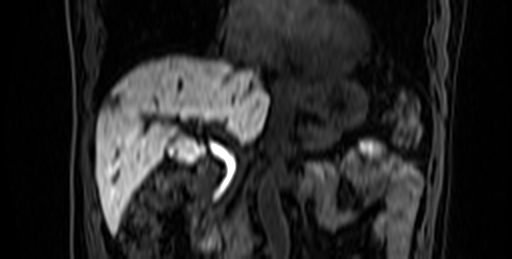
Gd-EOB-DTPA MRI, hepatobiliary phase, before liver resection, coronal reformat.
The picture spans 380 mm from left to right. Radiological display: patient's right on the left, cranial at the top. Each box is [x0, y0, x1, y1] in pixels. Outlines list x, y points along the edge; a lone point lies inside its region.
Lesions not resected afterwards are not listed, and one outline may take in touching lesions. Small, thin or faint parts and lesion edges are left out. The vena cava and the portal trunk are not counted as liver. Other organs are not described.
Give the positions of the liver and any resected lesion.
The liver is seen at outline 154,57 221,61 231,73 249,69 267,94 267,112 261,132 252,141 239,141 220,116 209,120 202,116 180,120 177,116 171,124 177,126 179,136 169,138 161,160 131,191 113,234 104,217 96,176 98,118 104,98 112,95 118,82 136,65. The focal liver lesion is seen at [102, 93, 121, 112], 18 mm across on this slice, hypointense relative to the liver.